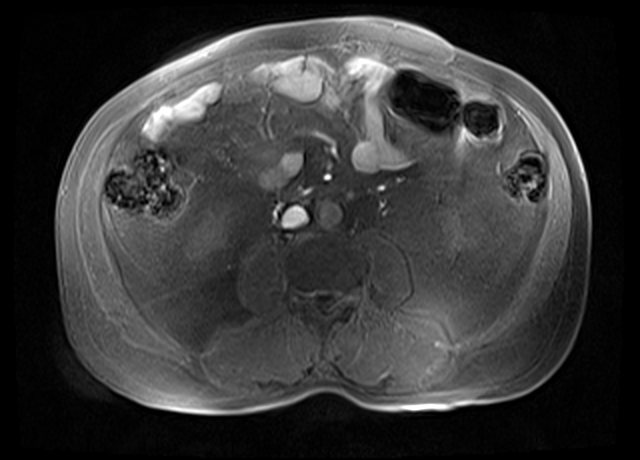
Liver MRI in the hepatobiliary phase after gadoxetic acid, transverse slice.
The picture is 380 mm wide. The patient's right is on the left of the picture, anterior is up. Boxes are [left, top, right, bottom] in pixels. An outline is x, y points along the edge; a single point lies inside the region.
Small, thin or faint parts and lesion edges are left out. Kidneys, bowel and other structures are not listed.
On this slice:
- Right back muscle group (paraspinal): (241, 365)
- Left back muscle group (paraspinal): outline 364,308 391,318 416,338 441,342 447,348 447,361 427,383 401,393 386,391 387,377 373,383 362,383 346,375 340,365 342,356 334,347 336,336 344,328 349,328